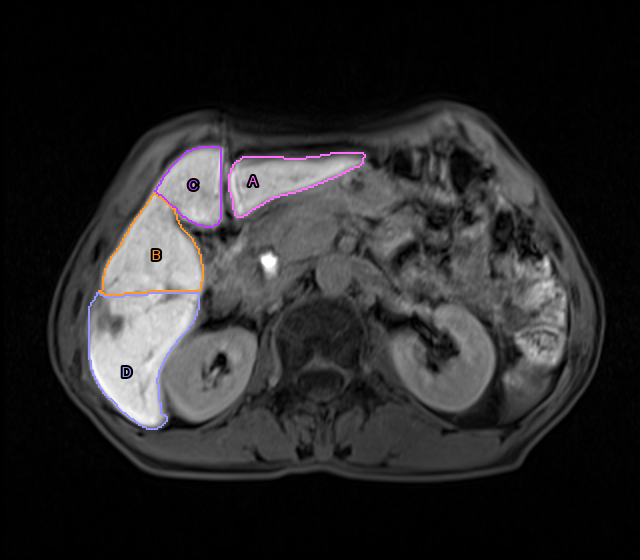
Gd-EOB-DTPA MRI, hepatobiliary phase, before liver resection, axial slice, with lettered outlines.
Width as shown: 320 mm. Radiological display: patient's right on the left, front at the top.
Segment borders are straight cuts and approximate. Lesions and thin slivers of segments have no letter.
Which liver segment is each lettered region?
A: segment III (left lateral section, inferior)
B: segment V (right anterior section, inferior)
C: segment IV (left medial section)
D: segment VI (right posterior section, inferior)